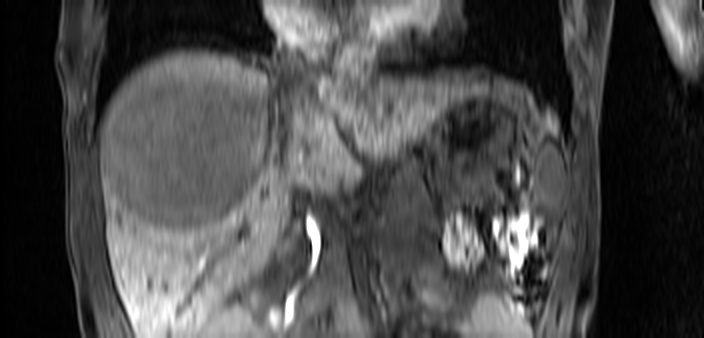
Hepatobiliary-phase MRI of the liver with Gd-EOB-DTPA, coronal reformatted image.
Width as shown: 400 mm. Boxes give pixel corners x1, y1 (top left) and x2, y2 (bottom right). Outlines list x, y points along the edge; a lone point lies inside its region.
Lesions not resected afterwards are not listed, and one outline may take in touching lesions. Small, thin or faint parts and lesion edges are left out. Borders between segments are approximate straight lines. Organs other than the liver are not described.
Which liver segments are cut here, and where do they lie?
Segment I: outline 313,100 331,101 335,107 331,114 335,117 339,135 349,143 363,175 361,183 354,189 329,194 326,200 313,200 306,186 295,184 290,173 296,162 294,138 312,114 306,107. Segment II occupies outline 323,79 370,79 373,85 491,85 491,93 486,99 471,99 468,105 445,105 425,128 425,135 415,136 404,147 353,147 354,138 342,130 332,114 336,109 332,101 316,99. Segment III: outline 356,148 403,148 403,151 399,157 364,157 362,152 356,152. Segment IV occupies outline 291,100 308,100 309,104 305,109 311,112 305,125 299,128 294,137 286,136 286,128 290,125 290,122 282,114 283,111 290,109. Segment V occupies outline 252,201 279,201 289,220 283,236 267,249 271,257 257,270 259,278 245,279 248,265 258,262 252,257 256,244 250,241 254,233 248,225 248,212 256,209. Segment VI lies at outline 249,200 255,207 247,212 247,225 253,233 249,241 255,244 251,257 257,262 247,265 240,284 225,289 221,299 207,307 209,315 199,323 197,337 133,332 110,267 106,201. Segment VII lies at outline 157,53 226,53 240,58 253,74 273,80 267,91 273,104 259,133 271,146 257,159 267,175 267,194 251,194 248,200 106,200 100,178 104,112 118,93 116,85. Segment VIII: (276, 167). The liver lesion lies at outline 157,53 216,53 237,79 254,79 267,91 271,120 257,188 248,205 229,210 208,231 159,231 119,210 112,194 106,165 114,143 102,135 106,117 124,80, located in segment VII with extension into segment VI, 109 mm across on this slice, hypointense relative to the liver.